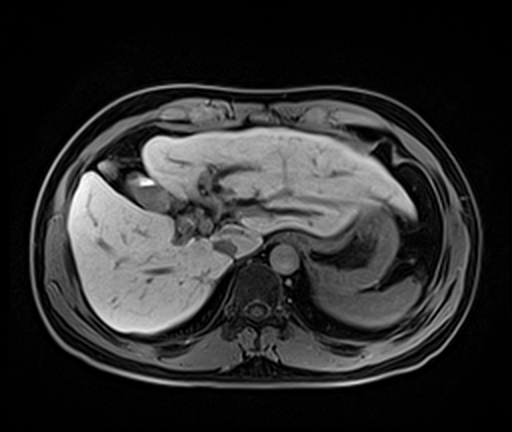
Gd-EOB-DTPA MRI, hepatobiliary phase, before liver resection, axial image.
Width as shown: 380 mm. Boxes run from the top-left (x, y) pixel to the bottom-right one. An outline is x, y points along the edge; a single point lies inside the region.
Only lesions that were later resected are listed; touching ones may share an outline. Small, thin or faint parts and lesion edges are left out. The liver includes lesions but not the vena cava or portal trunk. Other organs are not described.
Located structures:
- Liver: box (66, 126) to (415, 331) and point (185, 225)
- Spleen: (318, 278) to (419, 327)
- Hepatic lesion: (178, 216) to (193, 233); measuring 14 mm on this slice; hypointense to the surrounding liver